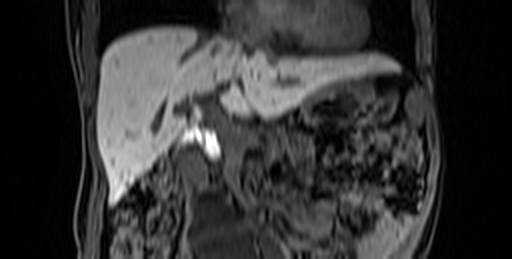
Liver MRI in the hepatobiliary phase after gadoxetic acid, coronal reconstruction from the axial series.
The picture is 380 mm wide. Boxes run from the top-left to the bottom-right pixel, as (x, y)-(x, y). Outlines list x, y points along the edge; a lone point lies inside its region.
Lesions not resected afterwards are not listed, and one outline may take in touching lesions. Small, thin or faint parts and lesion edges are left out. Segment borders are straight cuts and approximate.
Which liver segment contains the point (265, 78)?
Segment II.
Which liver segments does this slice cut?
Segments I, II, III, IV, V, VI, VII and VIII.
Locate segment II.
Outline (244, 49) (269, 49) (271, 57) (356, 57) (358, 53) (383, 53) (399, 65) (399, 71) (369, 72) (366, 76) (347, 76) (344, 80) (333, 80) (330, 84) (309, 92) (300, 100) (249, 100) (242, 87) (242, 74) (246, 63).
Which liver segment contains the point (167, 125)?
Segment V.
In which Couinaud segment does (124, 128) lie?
Segment VI.